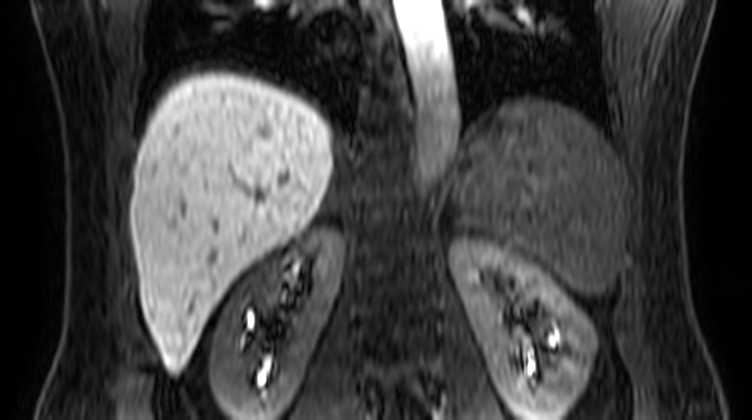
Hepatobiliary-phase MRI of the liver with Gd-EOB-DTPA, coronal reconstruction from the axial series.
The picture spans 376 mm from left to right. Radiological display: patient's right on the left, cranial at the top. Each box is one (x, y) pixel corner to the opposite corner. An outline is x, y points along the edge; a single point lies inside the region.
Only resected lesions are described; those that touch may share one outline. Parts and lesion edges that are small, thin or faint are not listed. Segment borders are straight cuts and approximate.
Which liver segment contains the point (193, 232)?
Segment VI.
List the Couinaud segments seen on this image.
Segments VI and VII.
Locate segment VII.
Outline 211,72 244,76 302,100 317,113 329,133 329,171 136,171 148,125 168,93 183,80 208,76.